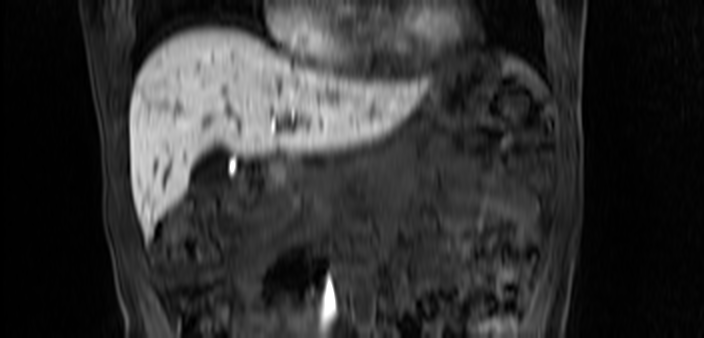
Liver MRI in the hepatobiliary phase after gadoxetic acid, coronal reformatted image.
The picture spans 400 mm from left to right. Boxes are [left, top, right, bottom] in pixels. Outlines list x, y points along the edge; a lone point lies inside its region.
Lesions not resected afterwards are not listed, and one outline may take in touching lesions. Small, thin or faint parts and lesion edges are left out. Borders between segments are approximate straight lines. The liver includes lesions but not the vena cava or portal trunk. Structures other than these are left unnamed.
Findings:
- Liver: outline 191,26 232,26 256,37 291,69 334,74 351,85 429,83 405,120 366,147 309,147 306,152 211,147 191,165 187,188 145,242 130,172 134,75 152,48
No resected lesion lies on this slice.